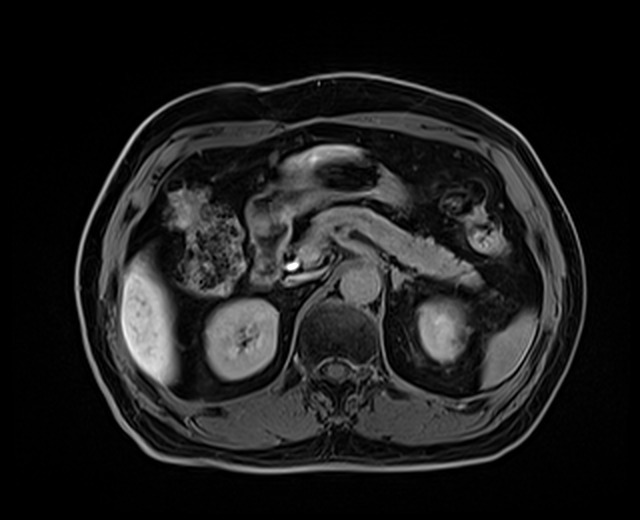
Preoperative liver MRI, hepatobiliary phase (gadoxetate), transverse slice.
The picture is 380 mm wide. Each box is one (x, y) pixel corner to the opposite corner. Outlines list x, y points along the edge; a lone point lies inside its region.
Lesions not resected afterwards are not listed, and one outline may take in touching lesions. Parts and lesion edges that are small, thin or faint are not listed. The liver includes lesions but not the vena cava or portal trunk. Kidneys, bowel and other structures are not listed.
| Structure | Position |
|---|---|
| liver | box (122, 258) to (173, 381) and outline 318,146 351,146 352,148 357,148 357,153 347,157 334,157 333,159 316,161 311,167 303,171 288,171 284,167 290,158 299,156 |
| spleen | outline 528,312 535,318 533,335 517,365 501,381 491,387 484,387 484,356 488,355 492,338 507,332 514,320 |
| right paraspinal muscle group (erector spinae) | (196, 392) to (333, 445) |
| left paraspinal muscle group (erector spinae) | (344, 392) to (475, 441) |